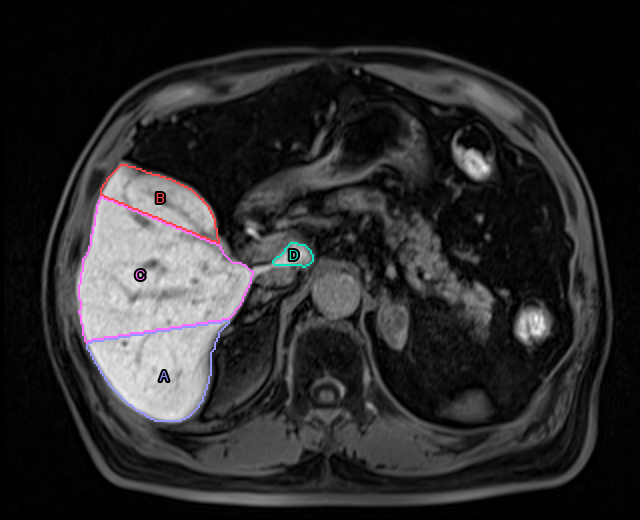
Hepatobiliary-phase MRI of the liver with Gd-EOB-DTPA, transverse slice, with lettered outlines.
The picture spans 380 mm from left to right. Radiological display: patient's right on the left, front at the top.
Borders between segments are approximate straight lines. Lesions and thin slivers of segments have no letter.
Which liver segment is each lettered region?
A: segment VI
B: segment IV
C: segment V
D: segment I